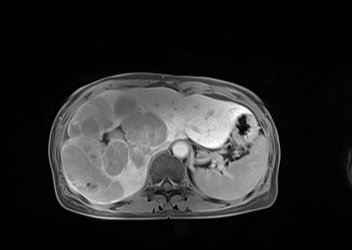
Gd-EOB-DTPA MRI, hepatobiliary phase, before liver resection, axial slice.
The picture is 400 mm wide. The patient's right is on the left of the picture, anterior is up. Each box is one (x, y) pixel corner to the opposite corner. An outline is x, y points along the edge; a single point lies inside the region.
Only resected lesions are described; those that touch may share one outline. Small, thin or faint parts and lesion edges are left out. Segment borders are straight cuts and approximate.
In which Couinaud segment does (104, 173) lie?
Couinaud segment VII.
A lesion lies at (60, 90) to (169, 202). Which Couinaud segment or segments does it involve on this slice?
Couinaud segments VII and VIII.
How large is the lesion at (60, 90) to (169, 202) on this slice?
About 135 mm.
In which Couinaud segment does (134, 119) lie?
Couinaud segment VIII.
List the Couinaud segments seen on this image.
Couinaud segments I, II, IV, VII and VIII.
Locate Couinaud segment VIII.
Outline 132,88 157,88 171,136 172,141 165,142 160,148 152,153 151,156 67,128 74,112 83,103 91,99 98,93 105,90 128,90.
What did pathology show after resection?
Hepatocellular carcinoma.